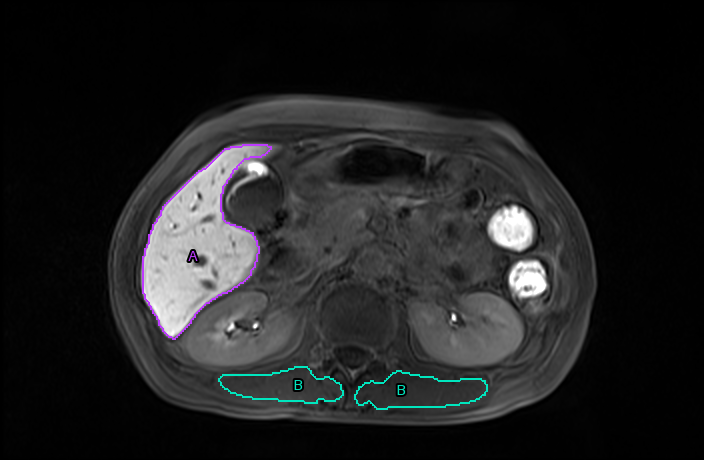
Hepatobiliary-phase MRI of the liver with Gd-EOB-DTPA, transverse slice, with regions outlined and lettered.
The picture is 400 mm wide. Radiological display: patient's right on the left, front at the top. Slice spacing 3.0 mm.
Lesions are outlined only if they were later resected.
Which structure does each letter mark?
A: liver
B: paraspinal muscle group (erector spinae)